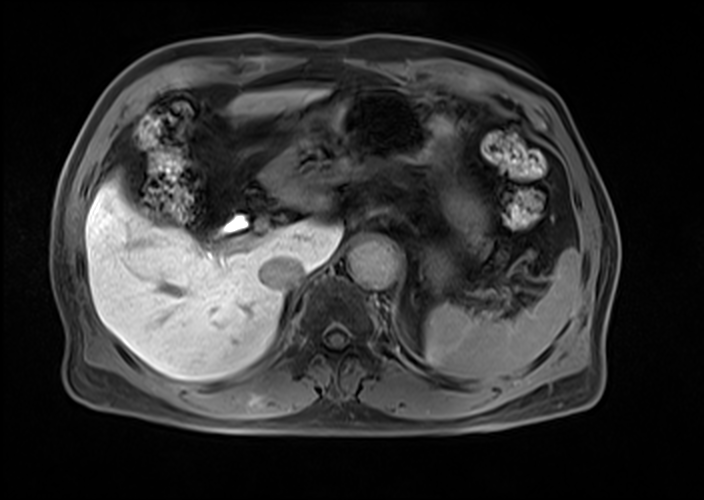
Preoperative liver MRI, hepatobiliary phase (gadoxetate), axial slice.
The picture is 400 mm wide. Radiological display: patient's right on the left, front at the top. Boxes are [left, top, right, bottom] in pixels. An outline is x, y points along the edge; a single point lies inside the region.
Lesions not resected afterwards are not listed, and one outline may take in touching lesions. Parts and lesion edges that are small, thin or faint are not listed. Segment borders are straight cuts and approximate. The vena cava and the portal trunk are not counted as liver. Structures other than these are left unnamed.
Liver: outline 106,180 117,180 127,205 136,214 185,230 216,258 247,254 266,234 296,222 343,226 343,235 329,259 309,273 287,257 261,266 261,283 283,290 283,311 271,347 247,371 213,381 180,381 144,363 96,313 88,283 84,230 90,206 and outline 284,84 329,84 333,86 333,93 311,103 269,115 228,117 224,111 226,104 238,94 261,92. The spleen is seen at outline 564,252 577,254 575,291 571,292 567,315 533,357 513,371 485,375 458,375 451,367 428,361 432,310 457,308 466,316 488,320 517,318 546,295 556,262.
No resected lesion lies on this slice.